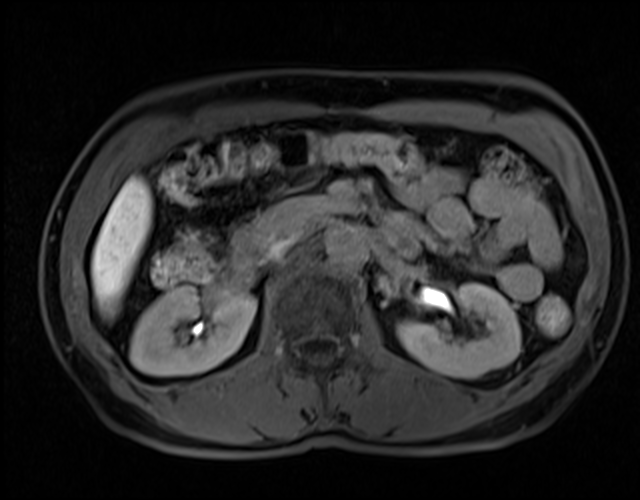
Gd-EOB-DTPA MRI, hepatobiliary phase, before liver resection, transverse slice.
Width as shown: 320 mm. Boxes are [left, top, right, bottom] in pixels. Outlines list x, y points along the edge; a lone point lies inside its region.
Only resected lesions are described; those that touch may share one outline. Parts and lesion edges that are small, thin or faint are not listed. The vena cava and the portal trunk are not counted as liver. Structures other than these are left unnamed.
{"liver": "[92, 172, 153, 319]", "right paraspinal muscle group (erector spinae)": "[178, 374, 321, 445]", "left paraspinal muscle group (erector spinae)": "[332, 368, 473, 437]"}
This slice passes through no resected lesion.